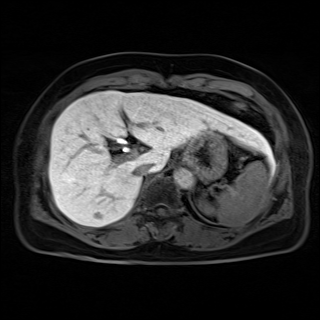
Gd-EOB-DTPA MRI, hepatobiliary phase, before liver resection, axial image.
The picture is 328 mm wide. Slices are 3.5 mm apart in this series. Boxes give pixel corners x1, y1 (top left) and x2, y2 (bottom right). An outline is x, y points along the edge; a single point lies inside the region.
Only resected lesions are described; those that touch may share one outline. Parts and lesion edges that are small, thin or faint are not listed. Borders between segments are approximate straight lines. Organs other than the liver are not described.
{"Couinaud segment I": "outline 154,147 165,148 170,152 170,154 166,164 160,171 149,173 149,169 153,167 155,164 149,162 138,165 135,162 134,158 151,150", "Couinaud segment III": "outline 137,91 187,97 260,130 275,160 275,173 270,183 268,184 266,157 234,143 222,133 208,131 193,135 171,151 161,146 152,148 141,142 132,135 130,93", "Couinaud segment IV": "outline 99,91 129,93 132,133 128,131 123,138 107,137 58,119 68,106 83,96", "Couinaud segment V": "outline 57,119 106,137 106,148 110,153 112,162 115,165 120,165 133,160 136,164 134,169 48,177 51,132", "Couinaud segment VI": "outline 131,170 133,170 134,176 142,177 141,185 130,210 124,216 111,223 103,226 80,225 67,217 54,201 49,178", "liver lesion": "outline 97,211 98,211 100,213 101,213 102,214 102,219 100,221 99,221 97,219 95,219 94,218 93,218 93,217 92,216 93,215 93,214 95,212 96,212; lying in Couinaud segment VI; measuring 12 mm on this slice; hypointense relative to the liver"}